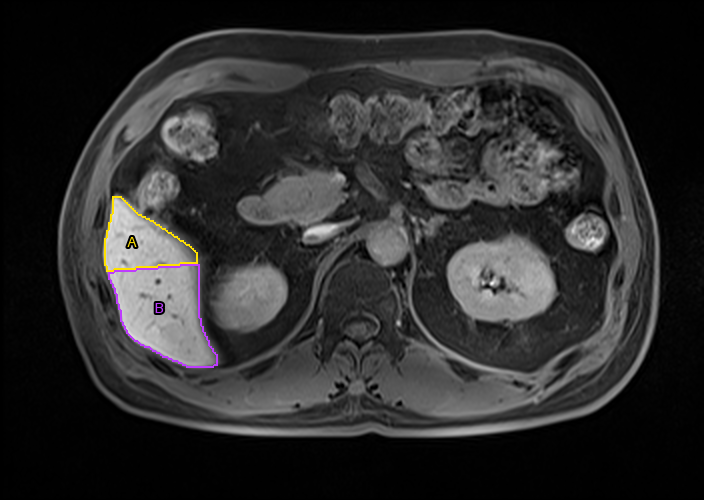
Gadoxetic acid (Gd-EOB-DTPA) enhanced liver MRI, hepatobiliary phase, axial slice, with lettered outlines.
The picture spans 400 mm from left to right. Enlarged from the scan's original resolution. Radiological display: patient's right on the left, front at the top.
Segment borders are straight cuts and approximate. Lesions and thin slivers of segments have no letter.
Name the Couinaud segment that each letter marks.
A: segment 5
B: segment 6